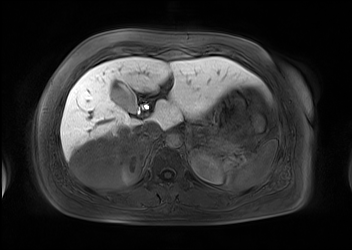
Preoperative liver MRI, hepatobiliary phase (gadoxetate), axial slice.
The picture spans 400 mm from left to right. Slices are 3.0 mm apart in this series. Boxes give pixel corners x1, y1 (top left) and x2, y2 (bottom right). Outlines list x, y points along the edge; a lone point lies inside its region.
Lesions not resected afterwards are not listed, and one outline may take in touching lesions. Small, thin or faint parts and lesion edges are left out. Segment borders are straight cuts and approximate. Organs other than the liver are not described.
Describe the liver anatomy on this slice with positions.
Segment I lies at outline 159,100 166,100 176,106 182,114 182,120 167,129 163,129 158,123 152,120 151,117 155,112 155,106. Segment III occupies outline 214,56 232,59 256,75 266,85 271,95 271,103 255,86 240,84 228,90 206,113 194,119 186,116 168,99 168,94 174,83 174,76 169,63. Segment IV is seen at outline 134,57 156,58 168,65 169,71 158,87 152,90 142,90 129,85 121,79 109,79 95,65 108,60. Segment V occupies outline 94,66 108,79 106,86 108,98 124,111 130,119 135,119 140,123 64,108 67,95 71,88 83,74. Segment VI is seen at outline 63,108 141,124 139,131 148,144 148,151 143,160 143,164 137,179 123,187 111,190 95,190 78,179 67,165 60,141 59,127. The liver lesion is seen at outline 122,124 137,129 143,138 144,153 140,157 138,177 133,182 120,188 95,190 78,179 70,170 69,161 72,149 75,146 80,145 88,138 110,132, located in segment VI, 91 mm across on this slice, darker than the surrounding parenchyma.